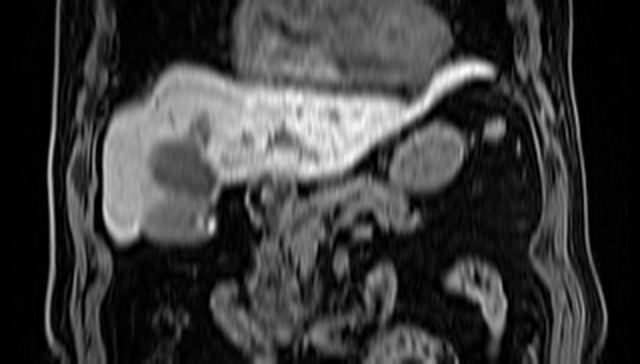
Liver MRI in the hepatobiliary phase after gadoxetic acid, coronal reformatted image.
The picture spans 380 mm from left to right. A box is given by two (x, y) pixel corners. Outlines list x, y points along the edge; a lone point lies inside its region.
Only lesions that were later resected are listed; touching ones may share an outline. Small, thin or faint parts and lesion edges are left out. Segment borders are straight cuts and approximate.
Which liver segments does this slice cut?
Segments II, III, IV, V and VIII.
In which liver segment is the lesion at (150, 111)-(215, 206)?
Segments V and VIII.
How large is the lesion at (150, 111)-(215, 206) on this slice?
About 59 mm.
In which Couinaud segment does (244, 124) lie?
Segment IV.